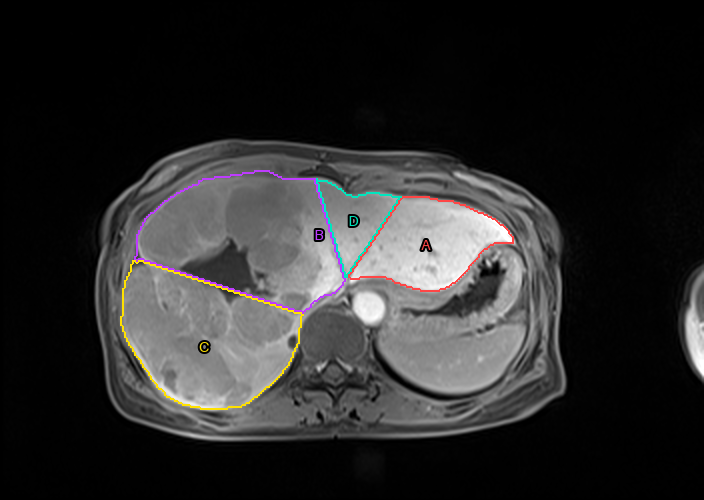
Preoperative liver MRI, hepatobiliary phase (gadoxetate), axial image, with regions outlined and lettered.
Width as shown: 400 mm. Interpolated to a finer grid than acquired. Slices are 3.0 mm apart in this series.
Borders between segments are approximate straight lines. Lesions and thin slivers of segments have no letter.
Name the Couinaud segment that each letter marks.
A: Couinaud segment II
B: Couinaud segment VIII
C: Couinaud segment VII
D: Couinaud segment IV